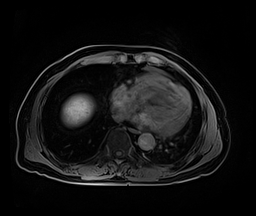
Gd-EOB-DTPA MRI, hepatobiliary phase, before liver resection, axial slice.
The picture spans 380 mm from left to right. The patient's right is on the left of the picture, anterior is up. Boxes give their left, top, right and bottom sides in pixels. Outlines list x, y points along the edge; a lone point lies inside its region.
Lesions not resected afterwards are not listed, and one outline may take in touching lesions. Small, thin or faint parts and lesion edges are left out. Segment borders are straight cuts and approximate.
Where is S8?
Outline (72, 97) (77, 97) (92, 106) (92, 110) (88, 118) (77, 124) (66, 123) (62, 117) (63, 108) (67, 101).
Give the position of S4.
Outline (80, 95) (83, 95) (84, 96) (88, 97) (92, 102) (92, 105) (91, 105) (89, 103) (88, 103) (85, 101) (84, 101) (82, 99) (81, 99) (79, 97) (77, 96) (79, 96).
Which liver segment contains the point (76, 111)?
S8.
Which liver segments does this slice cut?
S4 and S8.